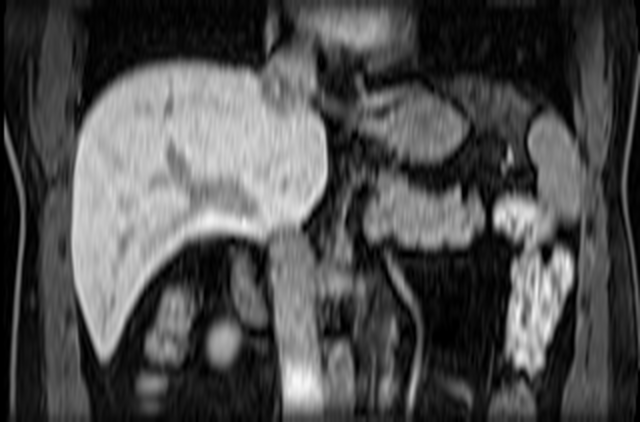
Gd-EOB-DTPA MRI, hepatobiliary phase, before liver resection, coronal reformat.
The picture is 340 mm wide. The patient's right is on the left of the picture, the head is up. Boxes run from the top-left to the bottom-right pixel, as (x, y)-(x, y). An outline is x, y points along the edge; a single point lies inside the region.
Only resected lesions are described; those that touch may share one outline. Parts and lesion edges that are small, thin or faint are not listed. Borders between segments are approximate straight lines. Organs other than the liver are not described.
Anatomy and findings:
- Segment I (caudate lobe): outline (295, 105) (308, 106) (311, 112) (319, 113) (327, 146) (327, 176) (321, 196) (302, 217) (265, 217) (258, 196) (258, 179) (268, 163) (280, 119) (292, 112)
- Segment V (right anterior section, inferior): outline (74, 191) (204, 191) (207, 202) (216, 204) (219, 211) (257, 222) (252, 230) (211, 230) (208, 236) (191, 236) (188, 243) (171, 250) (137, 291) (111, 354) (103, 362) (76, 288)
- Segment VIII (right anterior section, superior): (74, 59)-(279, 191)
No lesion that was later resected is cut by this slice.